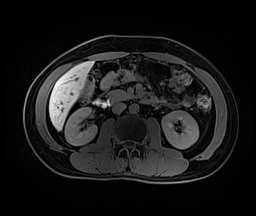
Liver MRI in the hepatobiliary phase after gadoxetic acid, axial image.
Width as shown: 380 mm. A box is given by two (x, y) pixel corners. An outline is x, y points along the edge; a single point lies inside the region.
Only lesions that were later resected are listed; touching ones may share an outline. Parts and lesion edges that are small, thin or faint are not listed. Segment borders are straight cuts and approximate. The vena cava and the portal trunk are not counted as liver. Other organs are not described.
Anatomy and findings:
- Liver: outline (88, 61) (92, 62) (92, 65) (86, 74) (83, 86) (73, 103) (68, 109) (62, 124) (62, 127) (58, 130) (53, 124) (49, 112) (49, 103) (53, 88) (57, 81) (69, 70) (79, 64)
- Right paraspinal musculature: (70, 153)-(124, 172)
- Left paraspinal musculature: (130, 151)-(188, 176)
No resected lesion lies on this slice.